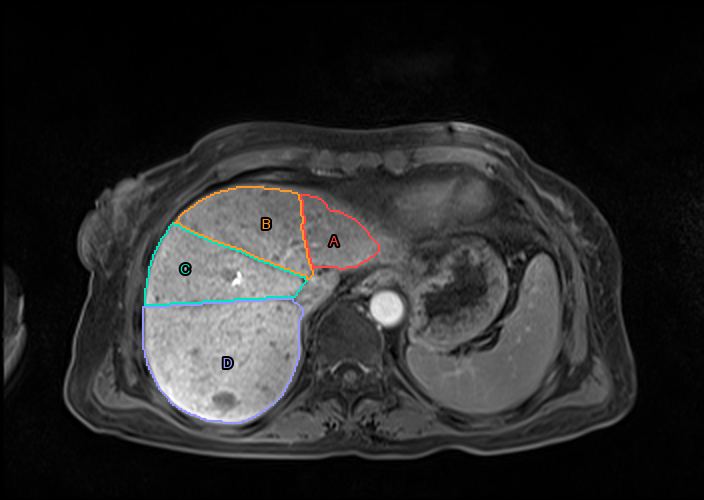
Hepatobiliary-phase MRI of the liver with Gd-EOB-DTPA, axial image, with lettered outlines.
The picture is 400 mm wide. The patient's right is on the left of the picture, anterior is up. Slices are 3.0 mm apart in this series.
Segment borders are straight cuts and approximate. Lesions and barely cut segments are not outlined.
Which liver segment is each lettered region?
A: Couinaud segment II
B: Couinaud segment IV
C: Couinaud segment VIII
D: Couinaud segment VII